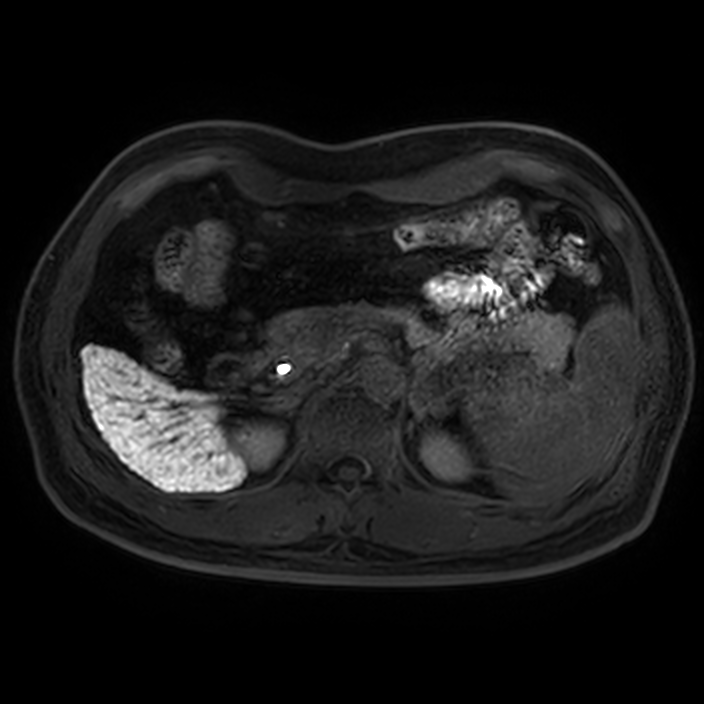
Gd-EOB-DTPA MRI, hepatobiliary phase, before liver resection, transverse slice.
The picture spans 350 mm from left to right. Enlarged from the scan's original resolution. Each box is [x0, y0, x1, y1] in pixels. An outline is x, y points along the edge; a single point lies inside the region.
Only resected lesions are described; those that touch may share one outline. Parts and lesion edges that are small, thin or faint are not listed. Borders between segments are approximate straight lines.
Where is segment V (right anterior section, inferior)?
Outline 88,346 111,350 152,378 205,396 213,404 207,421 215,431 124,461 110,445 86,399 82,352.
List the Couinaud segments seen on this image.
Segments V and VI.
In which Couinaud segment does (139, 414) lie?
Segment V (right anterior section, inferior).
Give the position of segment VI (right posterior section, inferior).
Outline 214,432 223,438 225,447 234,456 247,460 243,479 231,489 170,491 154,485 141,471 126,463.